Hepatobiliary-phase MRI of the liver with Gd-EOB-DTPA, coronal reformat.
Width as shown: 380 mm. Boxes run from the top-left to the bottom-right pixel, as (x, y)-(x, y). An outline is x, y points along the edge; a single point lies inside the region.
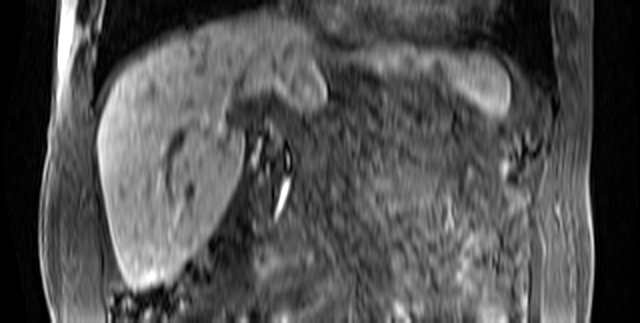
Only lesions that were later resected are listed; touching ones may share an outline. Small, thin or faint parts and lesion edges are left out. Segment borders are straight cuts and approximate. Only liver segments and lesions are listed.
Segment I lies at outline (305, 50) (310, 50) (315, 56) (325, 82) (325, 99) (318, 110) (295, 110) (274, 89) (276, 71) (286, 61) (292, 61) (294, 56) (302, 56). Segment II: (354, 40)-(507, 80). Segment III: (454, 81)-(507, 110). Segment IV is seen at outline (281, 20) (290, 20) (293, 25) (298, 25) (305, 31) (309, 41) (309, 49) (305, 49) (302, 55) (294, 55) (292, 60) (286, 60) (284, 65) (280, 44). Segment V: outline (158, 106) (248, 111) (245, 155) (229, 200) (205, 240) (176, 272) (146, 287) (131, 287) (116, 252) (130, 235) (136, 208) (164, 180) (150, 139). Segment VI: outline (107, 106) (157, 106) (149, 122) (149, 139) (163, 172) (161, 185) (146, 201) (139, 203) (129, 218) (129, 235) (117, 251) (112, 240) (98, 160) (98, 132). Segment VII occupies (108, 40)-(167, 105). Segment VIII occupies (158, 15)-(281, 105).
No resected lesion lies on this slice.